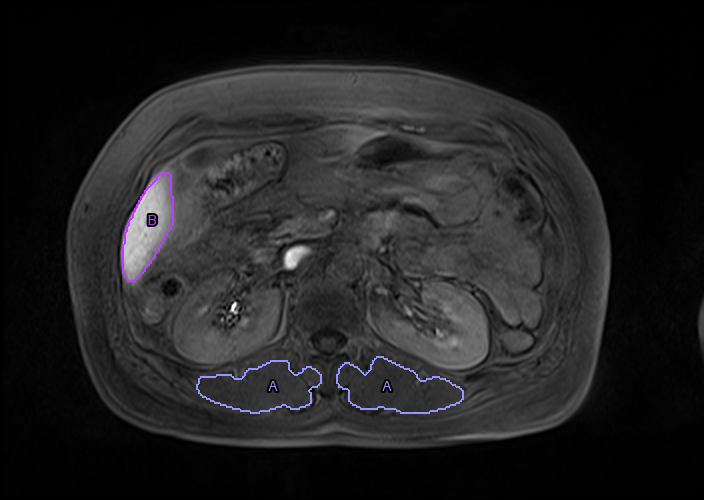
Preoperative liver MRI, hepatobiliary phase (gadoxetate), transverse slice, with lettered outlines.
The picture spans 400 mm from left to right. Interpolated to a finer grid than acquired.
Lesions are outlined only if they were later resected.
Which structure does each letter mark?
A: paraspinal musculature
B: liver